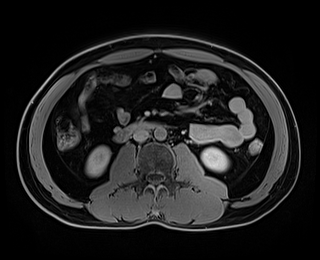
Hepatobiliary-phase MRI of the liver with Gd-EOB-DTPA, transverse slice.
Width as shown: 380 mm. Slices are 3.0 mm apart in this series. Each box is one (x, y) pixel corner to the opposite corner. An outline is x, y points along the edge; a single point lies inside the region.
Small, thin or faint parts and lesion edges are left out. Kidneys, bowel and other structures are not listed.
The right back muscle group (paraspinal) lies at (91, 190) to (152, 221). The left back muscle group (paraspinal) is seen at (159, 187) to (222, 222).